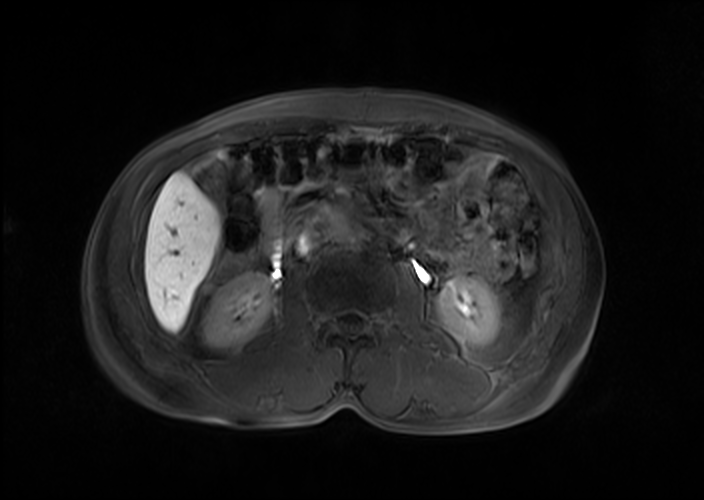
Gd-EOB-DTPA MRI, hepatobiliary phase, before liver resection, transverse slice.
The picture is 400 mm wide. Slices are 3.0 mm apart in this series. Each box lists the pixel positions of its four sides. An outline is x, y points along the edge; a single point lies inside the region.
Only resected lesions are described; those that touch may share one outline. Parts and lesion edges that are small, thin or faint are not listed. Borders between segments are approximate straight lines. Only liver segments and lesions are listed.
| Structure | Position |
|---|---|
| segment V | (185, 224) |
| segment VI | (172, 282) |